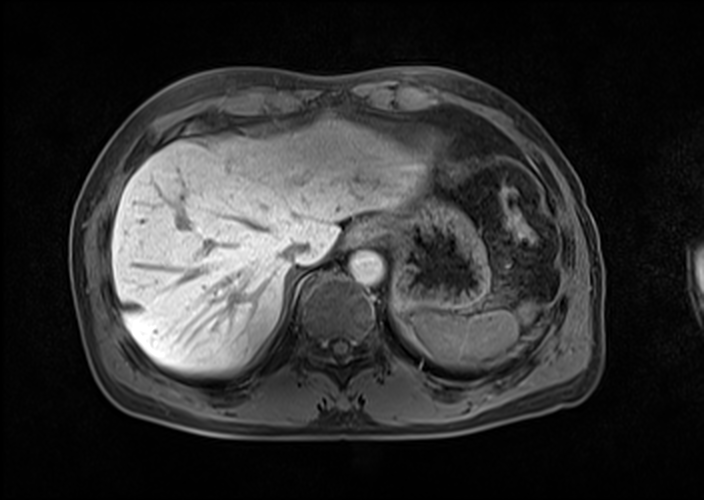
Liver MRI in the hepatobiliary phase after gadoxetic acid, transverse slice.
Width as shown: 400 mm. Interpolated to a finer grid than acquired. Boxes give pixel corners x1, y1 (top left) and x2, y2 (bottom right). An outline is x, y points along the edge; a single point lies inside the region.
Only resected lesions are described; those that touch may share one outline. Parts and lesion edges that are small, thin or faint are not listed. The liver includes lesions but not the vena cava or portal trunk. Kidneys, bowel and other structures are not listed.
Liver: x1=110 y1=120 x2=431 y2=375. The spleen occupies x1=416 y1=304 x2=535 y2=357.
No resected lesion lies on this slice.